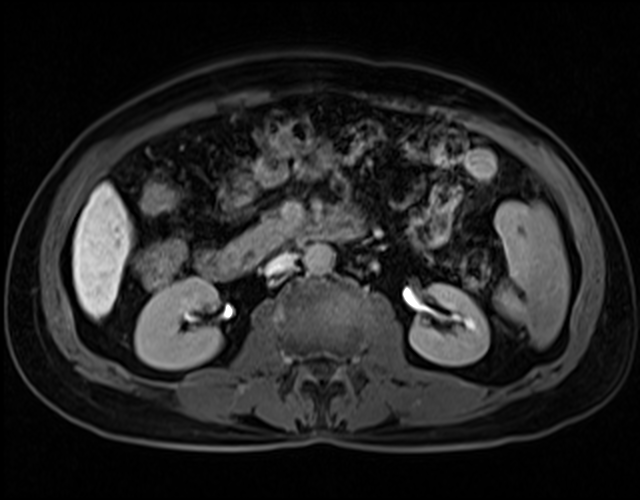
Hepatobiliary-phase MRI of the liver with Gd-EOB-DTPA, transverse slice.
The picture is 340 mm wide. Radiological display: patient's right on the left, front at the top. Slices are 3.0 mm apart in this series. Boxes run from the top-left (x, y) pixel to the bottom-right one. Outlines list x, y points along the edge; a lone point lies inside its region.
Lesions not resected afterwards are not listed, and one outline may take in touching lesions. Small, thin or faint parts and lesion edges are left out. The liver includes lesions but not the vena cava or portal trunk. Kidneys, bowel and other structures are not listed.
Anatomy and findings:
- Liver: (74, 184) to (129, 317)
- Spleen: (526, 204) to (567, 343)
- Right paraspinal musculature: (178, 380) to (313, 431)
- Left paraspinal musculature: (328, 380) to (481, 433)
This slice passes through no resected lesion.